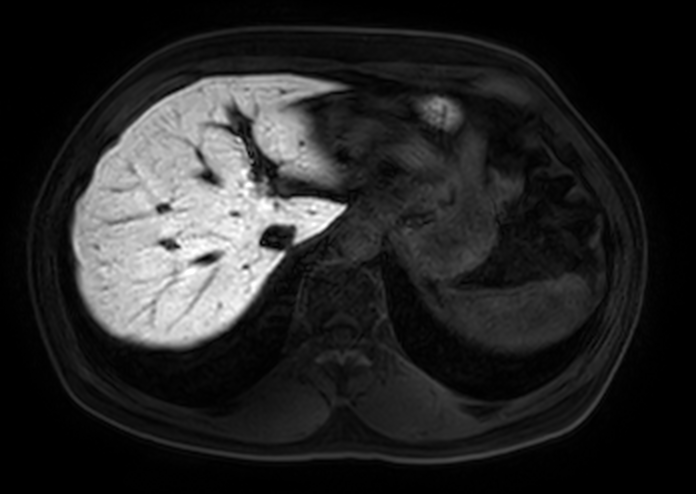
Liver MRI in the hepatobiliary phase after gadoxetic acid, transverse slice.
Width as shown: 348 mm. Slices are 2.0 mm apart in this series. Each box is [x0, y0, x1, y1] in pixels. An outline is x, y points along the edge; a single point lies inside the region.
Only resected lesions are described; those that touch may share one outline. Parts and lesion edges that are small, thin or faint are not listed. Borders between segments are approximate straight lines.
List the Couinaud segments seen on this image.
Segments I, III, IV, VII and VIII.
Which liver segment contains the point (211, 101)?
Segment IV.
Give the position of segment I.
Outline 270,198 323,198 347,205 311,239 290,247 296,226 270,225.
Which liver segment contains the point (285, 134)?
Segment III.